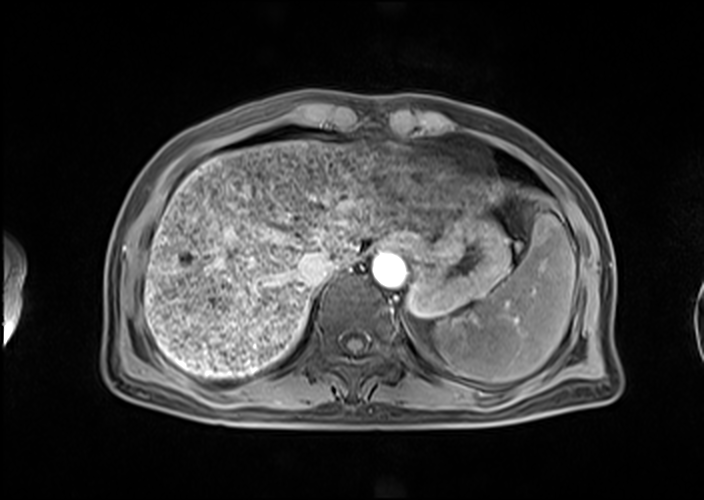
Gadoxetic acid (Gd-EOB-DTPA) enhanced liver MRI, hepatobiliary phase, axial image.
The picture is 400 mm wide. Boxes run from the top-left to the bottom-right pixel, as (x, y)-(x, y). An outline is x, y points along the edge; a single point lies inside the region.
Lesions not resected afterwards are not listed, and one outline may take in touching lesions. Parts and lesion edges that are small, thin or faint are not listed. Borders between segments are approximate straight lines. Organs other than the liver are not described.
Segment I (caudate lobe) occupies (310, 238)-(357, 257). Segment II (left lateral section, superior) is seen at (326, 144)-(491, 239). Segment IV (left medial section) is seen at outline (290, 140) (323, 140) (328, 146) (345, 150) (325, 237) (309, 249) (296, 251) (236, 223) (229, 215) (178, 195) (178, 186) (184, 178) (224, 152) (231, 154) (250, 146). Segment VII (right posterior section, superior) occupies outline (300, 280) (309, 288) (309, 299) (297, 343) (275, 363) (245, 375) (212, 377) (192, 373) (160, 351) (148, 327) (154, 320) (167, 318) (168, 314). Segment VIII (right anterior section, superior): outline (176, 194) (299, 252) (301, 255) (293, 264) (295, 281) (168, 313) (167, 317) (148, 323) (144, 313) (144, 290) (150, 248) (164, 212).
No lesion that was later resected is cut by this slice.